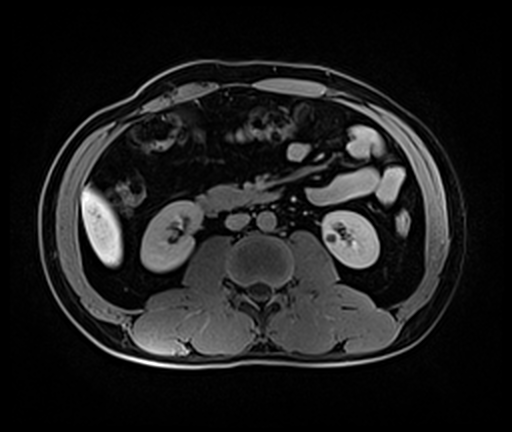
Gadoxetic acid (Gd-EOB-DTPA) enhanced liver MRI, hepatobiliary phase, transverse slice.
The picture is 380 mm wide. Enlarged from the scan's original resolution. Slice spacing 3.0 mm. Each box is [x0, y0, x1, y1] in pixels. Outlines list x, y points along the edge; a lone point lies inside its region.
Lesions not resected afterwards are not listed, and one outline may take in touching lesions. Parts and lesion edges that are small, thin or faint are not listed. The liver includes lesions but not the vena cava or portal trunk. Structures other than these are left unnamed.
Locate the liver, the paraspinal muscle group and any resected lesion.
The liver is seen at outline 86,190 95,194 107,206 115,220 121,250 115,263 102,261 88,237 82,215 82,196. The right paraspinal muscle group lies at outline 208,308 225,308 249,318 253,322 253,341 233,353 202,353 194,349 191,341 186,341 183,344 187,348 185,355 160,355 146,351 134,337 136,322 146,314. The left paraspinal muscle group lies at outline 300,302 339,308 346,312 387,312 397,322 397,335 387,345 365,353 348,353 343,341 338,341 331,349 319,353 300,353 282,349 272,341 270,322 274,316 282,312 291,312.
No lesion that was later resected is cut by this slice.